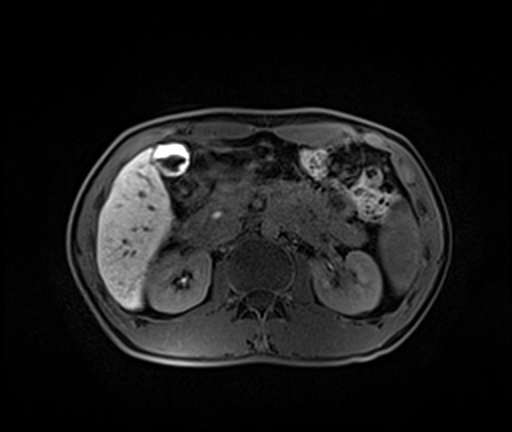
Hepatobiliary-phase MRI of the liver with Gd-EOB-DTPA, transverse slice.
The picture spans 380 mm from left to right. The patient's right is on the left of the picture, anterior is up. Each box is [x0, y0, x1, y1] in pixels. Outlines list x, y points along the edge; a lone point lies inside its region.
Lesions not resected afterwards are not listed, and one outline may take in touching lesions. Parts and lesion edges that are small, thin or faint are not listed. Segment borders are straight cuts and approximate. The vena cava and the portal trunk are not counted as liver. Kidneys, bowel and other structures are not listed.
On this slice:
- Liver: outline 142,152 149,152 149,161 165,188 171,221 145,266 139,305 130,309 124,307 110,293 100,273 98,222 118,174 128,162
- Spleen: outline 398,202 405,202 409,206 417,234 415,273 409,285 403,289 396,287 394,278 382,265 384,226
- Right back muscle group (paraspinal): outline 230,310 237,312 234,324 255,324 255,335 245,344 249,349 235,357 231,353 200,355 160,351 148,347 136,333 136,328 146,322 177,324 211,320 216,316 227,316
- Left back muscle group (paraspinal): outline 292,308 298,314 307,314 322,320 335,320 354,326 371,326 375,328 377,335 367,345 341,353 282,355 270,345 266,337 266,326 272,322 291,324